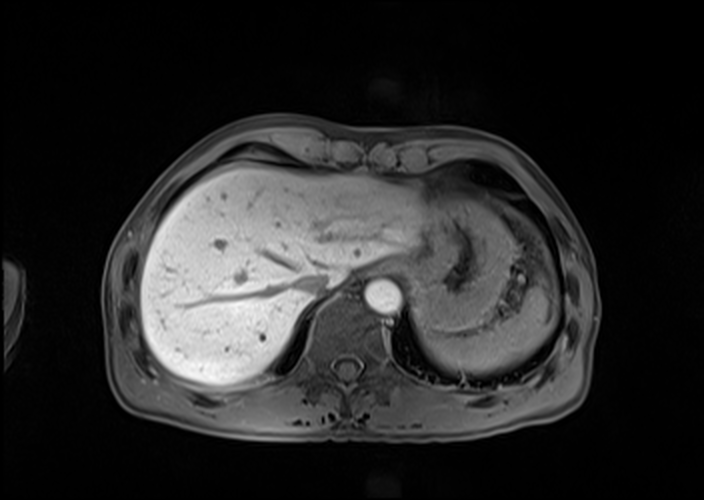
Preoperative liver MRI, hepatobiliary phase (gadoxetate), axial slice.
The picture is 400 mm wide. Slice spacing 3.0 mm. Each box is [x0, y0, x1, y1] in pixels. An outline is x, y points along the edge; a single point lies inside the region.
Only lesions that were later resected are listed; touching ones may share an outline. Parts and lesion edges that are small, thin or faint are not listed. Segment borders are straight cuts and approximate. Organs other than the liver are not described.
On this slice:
- Segment I (caudate lobe): outline 316,264 319,264 320,266 343,266 344,268 349,268 351,273 349,274 349,277 345,281 342,281 339,285 330,285 325,277 322,277 321,275 308,275 306,273 308,268 311,268
- Segment II (left lateral section, superior): outline 336,176 367,178 409,194 429,214 429,225 421,241 407,251 382,255 353,271 343,265 316,263 314,228 318,180
- Segment IV (left medial section): outline 236,168 269,168 306,180 319,178 313,228 315,265 307,268 305,277 182,201 188,192 204,182
- Segment VII (right posterior section, superior): outline 294,286 311,294 311,301 299,312 279,355 267,367 245,379 210,383 178,375 160,363 146,341 148,332
- Segment VIII (right anterior section, superior): outline 178,200 303,279 293,287 144,333 140,282 146,258 158,228
No resected lesion lies on this slice.